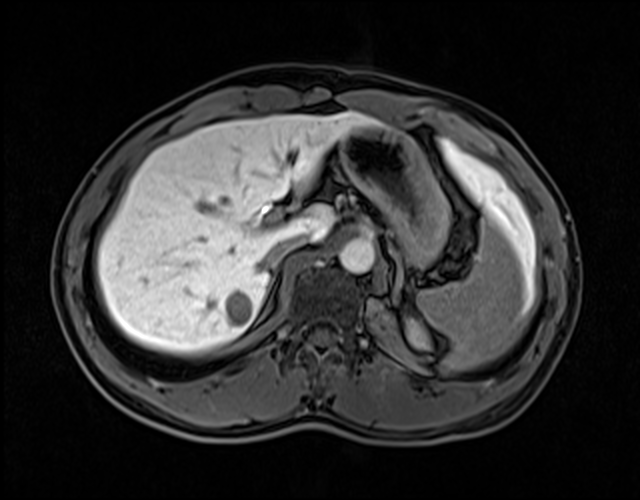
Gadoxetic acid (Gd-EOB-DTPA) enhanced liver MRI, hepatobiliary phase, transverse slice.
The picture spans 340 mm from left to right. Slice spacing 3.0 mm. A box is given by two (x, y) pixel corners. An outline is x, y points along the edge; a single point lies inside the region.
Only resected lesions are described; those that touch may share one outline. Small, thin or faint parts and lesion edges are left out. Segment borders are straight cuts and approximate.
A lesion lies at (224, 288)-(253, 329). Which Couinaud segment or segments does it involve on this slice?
Segment 7.
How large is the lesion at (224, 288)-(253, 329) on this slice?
About 22 mm.
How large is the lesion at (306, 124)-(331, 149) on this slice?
About 16 mm.
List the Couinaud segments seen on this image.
Segments 1, 3, 4, 7 and 8.
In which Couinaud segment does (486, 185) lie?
Segment 3.
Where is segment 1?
Outline (316, 204) (325, 204) (333, 214) (331, 225) (329, 226) (327, 233) (321, 239) (310, 239) (307, 235) (296, 235) (295, 237) (282, 239) (281, 241) (276, 241) (274, 243) (272, 232) (285, 226) (288, 222) (303, 216).